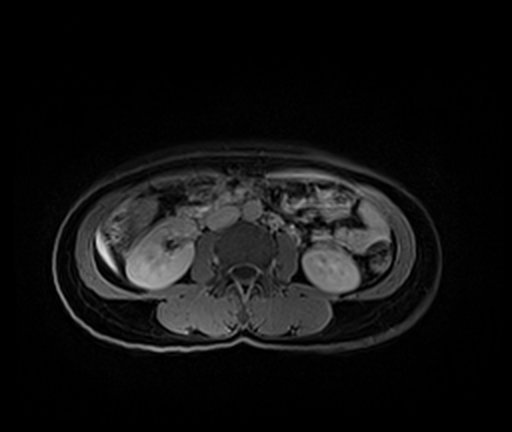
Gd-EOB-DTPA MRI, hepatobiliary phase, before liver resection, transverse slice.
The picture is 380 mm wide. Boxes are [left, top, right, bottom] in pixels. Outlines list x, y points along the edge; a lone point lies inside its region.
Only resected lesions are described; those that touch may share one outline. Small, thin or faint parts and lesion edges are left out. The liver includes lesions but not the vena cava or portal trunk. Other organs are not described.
{"right paraspinal musculature": "outline 200,292 205,292 212,298 235,296 239,300 237,321 227,333 204,333 199,329 176,331 160,319 158,308 162,302", "left paraspinal musculature": "outline 276,294 293,294 329,302 333,308 333,317 317,333 300,333 297,327 289,333 266,331 254,323 250,304 254,298 271,298"}
This slice passes through no resected lesion.